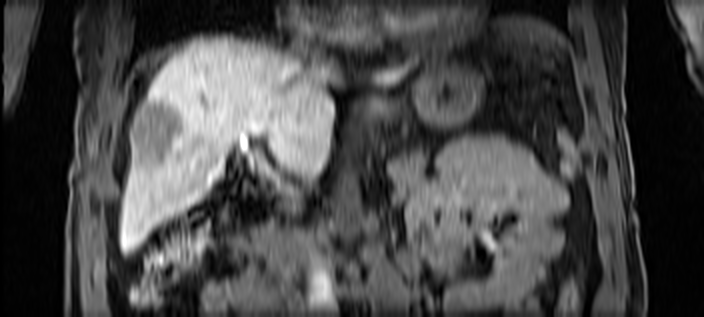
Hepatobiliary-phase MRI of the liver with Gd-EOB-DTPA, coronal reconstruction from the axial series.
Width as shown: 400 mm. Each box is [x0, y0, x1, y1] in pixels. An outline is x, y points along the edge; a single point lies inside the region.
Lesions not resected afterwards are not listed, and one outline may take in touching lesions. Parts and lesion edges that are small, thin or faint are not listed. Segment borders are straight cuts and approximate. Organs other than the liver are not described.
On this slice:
- Segment I: outline 313,84 323,85 333,107 329,151 318,173 297,173 294,168 285,168 274,157 270,128 302,85
- Segment II: outline 383,69 404,69 405,72 396,84 379,84 378,75
- Segment IV: outline 288,58 294,58 296,63 300,63 309,79 313,74 313,83 302,84 293,99 288,99
- Segment V: outline 134,143 231,143 231,146 225,149 227,157 211,181 211,188 201,199 151,226 143,241 125,253 120,228
- Segment VIII: outline 197,37 234,37 237,42 256,42 259,48 282,53 287,58 287,104 269,131 241,136 238,142 133,142 134,117 148,99 156,75 178,48
- Focal liver lesion: outline 145,100 164,100 167,106 176,106 183,112 183,130 173,138 171,157 163,159 166,168 139,168 136,162 134,117; lying in segment VIII, extending into segment V; longest diameter 41 mm here; hypointense to the surrounding liver